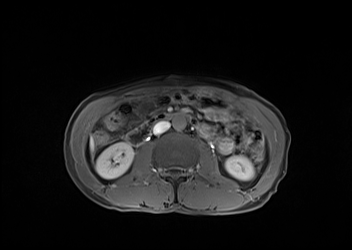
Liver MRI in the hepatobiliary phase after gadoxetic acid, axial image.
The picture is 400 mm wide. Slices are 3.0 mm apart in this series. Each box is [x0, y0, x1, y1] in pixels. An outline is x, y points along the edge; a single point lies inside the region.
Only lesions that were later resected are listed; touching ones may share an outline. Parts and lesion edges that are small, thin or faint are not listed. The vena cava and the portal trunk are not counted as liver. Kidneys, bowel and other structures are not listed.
The right paraspinal muscle group (erector spinae) occupies outline 158,182 165,183 170,186 172,192 171,200 169,202 164,202 162,207 156,208 148,206 144,203 120,203 111,199 106,194 106,190 113,186 126,185 132,187 143,187. Left paraspinal muscle group (erector spinae): outline 194,181 198,181 208,188 236,192 242,196 242,199 239,203 227,207 215,206 194,208 186,206 178,198 178,190 181,184.